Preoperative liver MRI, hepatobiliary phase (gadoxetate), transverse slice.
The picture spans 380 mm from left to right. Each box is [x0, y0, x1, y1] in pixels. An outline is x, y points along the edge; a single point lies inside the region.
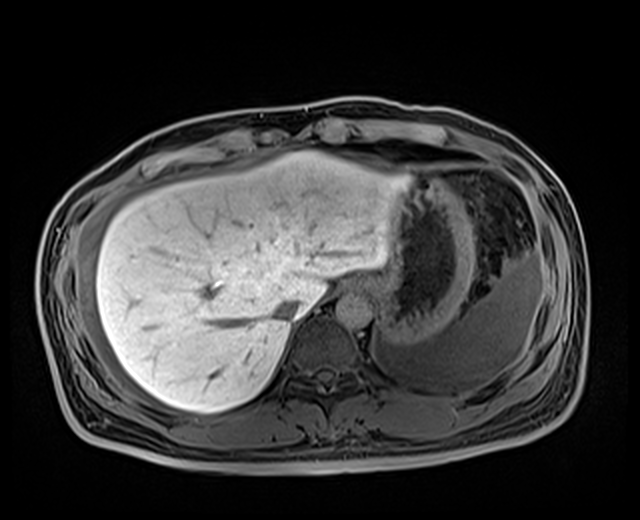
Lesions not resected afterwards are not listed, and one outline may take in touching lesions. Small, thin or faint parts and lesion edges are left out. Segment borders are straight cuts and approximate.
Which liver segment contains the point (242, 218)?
Couinaud segment IV.
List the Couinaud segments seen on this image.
Couinaud segments I, II, IV, VII and VIII.
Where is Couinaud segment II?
Outline 306,150 357,164 378,174 407,178 407,185 395,198 389,220 387,255 381,265 350,269 327,279 300,275 296,271 290,216 282,184 272,162 286,154.
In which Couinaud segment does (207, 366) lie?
Couinaud segment VII.